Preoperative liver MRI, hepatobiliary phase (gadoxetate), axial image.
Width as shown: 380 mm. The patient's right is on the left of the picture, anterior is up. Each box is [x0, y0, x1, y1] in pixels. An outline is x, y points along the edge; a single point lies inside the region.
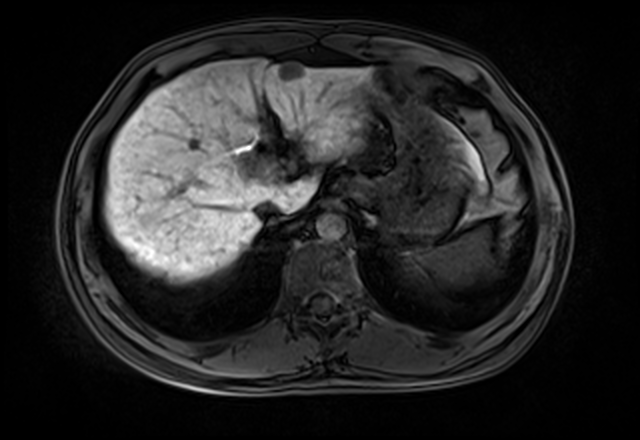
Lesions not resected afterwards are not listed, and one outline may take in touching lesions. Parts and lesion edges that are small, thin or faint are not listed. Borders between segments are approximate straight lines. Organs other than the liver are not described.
{"segment 1": "(289, 197)", "segment 3": "(321, 104)", "segment 4": "(229, 91)", "segment 7": "(168, 235)", "segment 8": "(170, 146)", "focal liver lesion": "[278, 62, 305, 81]; lying in segment 3; longest diameter 17 mm here; hypointense relative to the liver"}